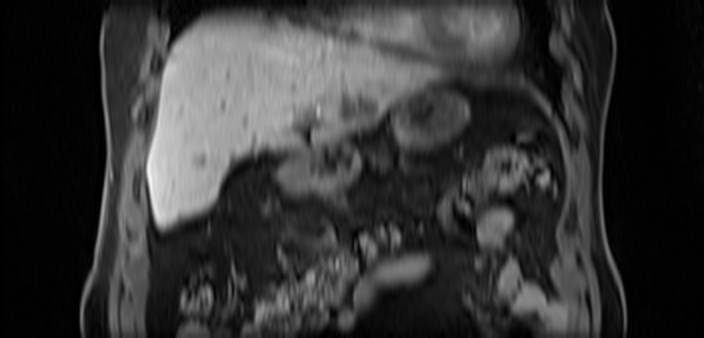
Hepatobiliary-phase MRI of the liver with Gd-EOB-DTPA, coronal reformat.
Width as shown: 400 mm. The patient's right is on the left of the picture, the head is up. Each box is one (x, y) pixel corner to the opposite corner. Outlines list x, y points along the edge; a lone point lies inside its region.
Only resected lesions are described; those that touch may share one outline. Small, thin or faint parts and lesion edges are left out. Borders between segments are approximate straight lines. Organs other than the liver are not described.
Segment II is seen at (367, 86). Segment III lies at (324, 129). Segment IV is seen at (290, 69). Segment V: (183, 178). Segment VIII is seen at (206, 70). The hepatic lesion is seen at (340, 90) to (377, 126), lying in segment II, partly also segment III, 28 mm across on this slice, hypointense to the surrounding liver.